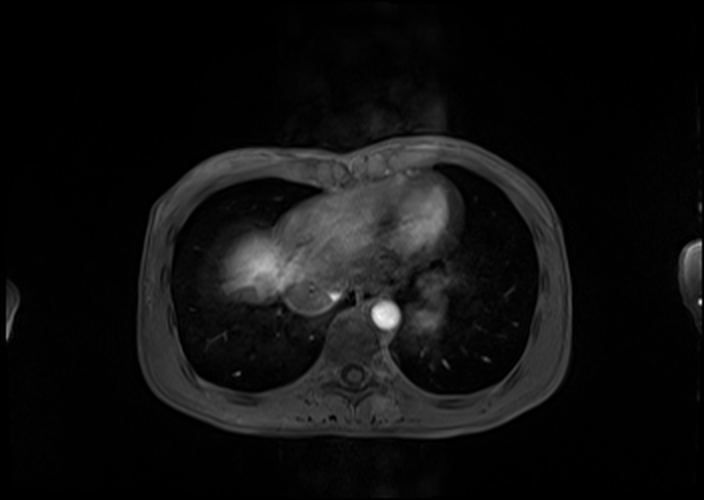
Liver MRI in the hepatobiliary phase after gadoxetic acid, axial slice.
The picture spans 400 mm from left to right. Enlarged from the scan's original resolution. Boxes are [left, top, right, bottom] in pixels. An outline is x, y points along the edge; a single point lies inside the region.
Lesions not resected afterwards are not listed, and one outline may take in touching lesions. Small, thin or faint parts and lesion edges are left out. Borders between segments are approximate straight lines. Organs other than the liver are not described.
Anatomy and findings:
- Segment VIII: [230, 240, 281, 305]
- Focal liver lesion: [230, 274, 279, 305]; in segment VIII; 29 mm across on this slice; hypointense to the surrounding liver